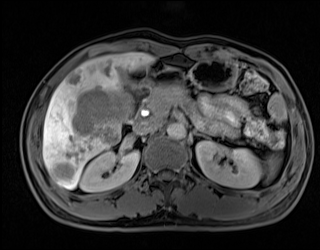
Hepatobiliary-phase MRI of the liver with Gd-EOB-DTPA, axial image.
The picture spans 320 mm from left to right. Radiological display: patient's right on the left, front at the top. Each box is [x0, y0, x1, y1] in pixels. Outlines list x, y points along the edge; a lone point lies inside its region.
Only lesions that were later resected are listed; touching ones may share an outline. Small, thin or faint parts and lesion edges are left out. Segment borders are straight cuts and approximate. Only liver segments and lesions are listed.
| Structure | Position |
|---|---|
| Couinaud segment IV | outline 126,53 142,53 148,55 152,59 136,68 128,68 116,65 110,56 |
| Couinaud segment V | outline 108,56 115,65 112,66 120,83 136,100 133,115 124,123 120,139 44,141 45,118 57,88 71,72 81,65 91,60 |
| Couinaud segment VI | outline 71,141 118,141 90,157 83,164 76,184 72,188 68,188 60,185 51,177 43,156 43,142 |
| liver lesion | outline 117,83 136,100 120,139 111,145 98,143 79,166 71,185 54,181 50,171 54,164 66,161 62,153 67,150 68,135 73,133 70,121 77,96 96,85 115,89 and outline 78,68 80,68 81,69 81,72 79,74 80,76 79,81 76,84 67,84 66,83 66,79 67,77 70,74 71,72 74,72 75,73 76,70 and outline 109,58 112,59 110,78 106,77 99,71 98,69 91,74 89,74 88,72 85,70 85,68 87,66 98,63 100,61 105,62; lying in Couinaud segment V, extending into Couinaud segment VI; 118 mm across on this slice (largest piece); darker than the surrounding parenchyma |